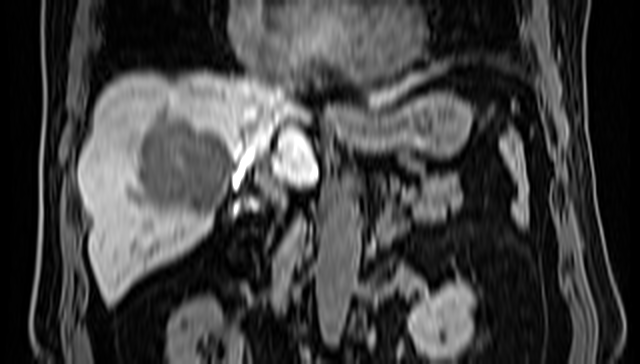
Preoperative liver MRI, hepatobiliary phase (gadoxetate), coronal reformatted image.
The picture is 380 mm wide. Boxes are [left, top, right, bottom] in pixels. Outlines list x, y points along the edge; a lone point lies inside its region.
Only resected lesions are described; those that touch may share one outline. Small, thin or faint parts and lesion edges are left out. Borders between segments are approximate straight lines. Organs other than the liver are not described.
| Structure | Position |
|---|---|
| Couinaud segment I | outline 285,116 296,116 303,122 319,173 314,186 295,186 292,181 279,181 272,175 272,163 266,152 274,150 274,142 278,140 276,127 |
| Couinaud segment II | outline 437,66 441,69 436,75 430,80 423,80 420,85 413,85 410,90 405,90 394,105 369,105 362,99 363,96 376,96 387,86 398,86 407,76 428,76 |
| Couinaud segment IV | outline 260,81 263,86 278,86 287,102 287,109 293,112 293,115 283,117 275,127 271,140 265,142 265,146 262,122 256,119 262,112 254,94 |
| Couinaud segment V | outline 78,167 233,167 239,175 229,183 229,190 211,213 213,221 207,236 199,238 193,251 145,272 117,307 108,307 90,261 90,223 82,205 |
| Couinaud segment VIII | outline 127,71 160,71 163,76 194,76 197,71 210,71 223,81 259,81 253,94 261,112 255,119 261,122 263,155 255,156 246,166 78,166 98,97 109,81 124,76 |
| focal liver lesion | outline 149,121 192,121 194,131 218,131 229,142 233,165 225,183 227,190 217,193 217,210 209,216 190,216 188,211 181,216 160,216 154,210 154,203 138,180; lying in Couinaud segments V and VIII; longest diameter 67 mm here; hypointense to the surrounding liver |